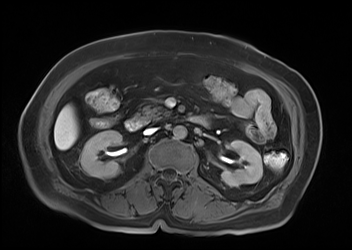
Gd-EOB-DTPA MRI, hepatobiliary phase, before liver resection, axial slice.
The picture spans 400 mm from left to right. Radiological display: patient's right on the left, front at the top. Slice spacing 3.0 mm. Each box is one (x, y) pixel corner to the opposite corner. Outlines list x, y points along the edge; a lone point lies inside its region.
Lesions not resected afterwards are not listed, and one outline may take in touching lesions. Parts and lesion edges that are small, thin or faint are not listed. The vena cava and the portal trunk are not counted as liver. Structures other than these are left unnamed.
{"liver": "(54, 102) to (78, 149)", "right paraspinal musculature": "(100, 181) to (162, 215)", "left paraspinal musculature": "(172, 186) to (234, 221)"}